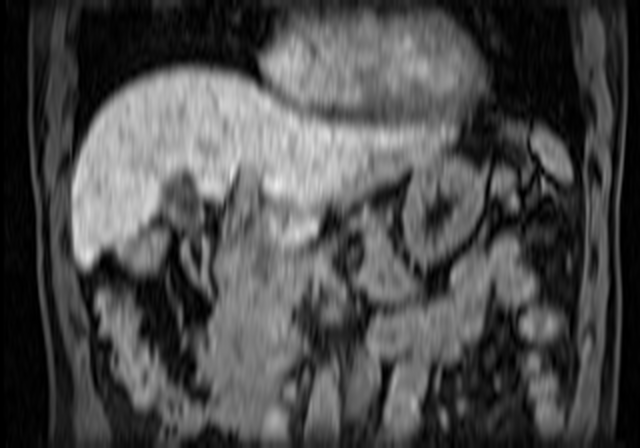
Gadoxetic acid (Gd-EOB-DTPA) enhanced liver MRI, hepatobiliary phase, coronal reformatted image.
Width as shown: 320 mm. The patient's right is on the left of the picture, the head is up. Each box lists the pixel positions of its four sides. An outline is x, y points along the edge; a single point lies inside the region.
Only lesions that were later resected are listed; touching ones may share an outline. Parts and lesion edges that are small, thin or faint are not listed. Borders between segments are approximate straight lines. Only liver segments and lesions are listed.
{"S1": "left=268, top=217, right=323, bottom=245", "S2": "left=256, top=112, right=459, bottom=182", "S3": "outline (253, 231) (274, 231) (281, 245) (290, 245) (293, 252) (310, 252) (310, 258) (281, 260) (283, 266) (308, 266) (309, 271) (293, 272) (278, 293) (272, 286) (247, 286) (246, 267) (222, 253) (238, 252) and box left=264, top=182, right=385, bottom=222", "S4": "outline (199, 63) (212, 63) (215, 70) (240, 70) (281, 106) (281, 138) (275, 152) (257, 169) (254, 181) (223, 183) (231, 190) (228, 202) (203, 202) (190, 180) (197, 168) (208, 166) (208, 141) (200, 131)", "S5": "left=72, top=189, right=159, bottom=272", "S8": "left=70, top=63, right=207, bottom=188", "liver lesion": "outline (247, 245) (290, 245) (293, 252) (318, 252) (319, 257) (281, 258) (281, 266) (308, 266) (309, 271) (281, 272) (275, 293) (272, 286) (252, 285) (248, 278) (252, 265) (222, 257) (223, 252) (244, 252) and box left=236, top=161, right=273, bottom=181 and outline (369, 126) (408, 126) (410, 132) (413, 126) (448, 126) (447, 145) (430, 167) (395, 167) (392, 174) (377, 174) (374, 188) (311, 195) (311, 189) (334, 187) (339, 161) (358, 161) (371, 147) (400, 145) (394, 132) (369, 132); located in S2, partly also S3; longest diameter 75 mm here (largest piece)"}